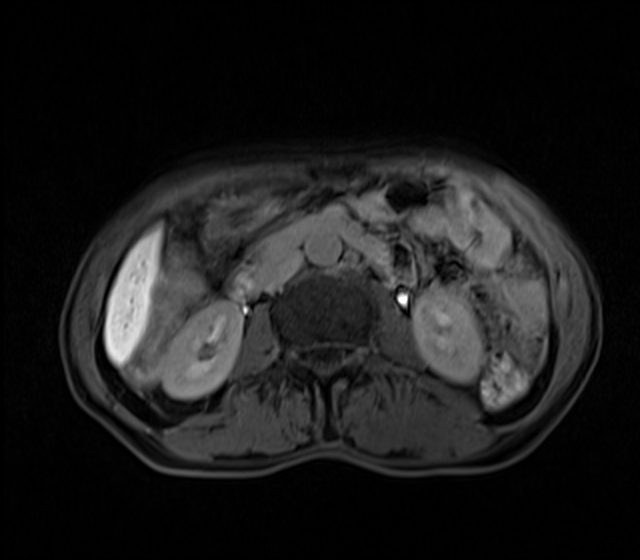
Gd-EOB-DTPA MRI, hepatobiliary phase, before liver resection, transverse slice.
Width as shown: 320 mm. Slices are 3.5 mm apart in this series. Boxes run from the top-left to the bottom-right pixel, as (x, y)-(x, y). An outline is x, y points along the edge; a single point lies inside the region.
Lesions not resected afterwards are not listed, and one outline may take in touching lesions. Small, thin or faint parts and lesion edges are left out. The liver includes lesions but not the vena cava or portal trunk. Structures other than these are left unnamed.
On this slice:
- Liver: outline (158, 222) (163, 229) (157, 246) (157, 269) (147, 294) (145, 333) (135, 351) (123, 363) (116, 363) (106, 347) (106, 318) (112, 290) (132, 248)
- Right back muscle group (paraspinal): outline (252, 384) (260, 398) (269, 396) (274, 404) (305, 392) (315, 420) (305, 428) (305, 443) (296, 441) (277, 451) (211, 453) (190, 453) (172, 445) (174, 432) (221, 428) (238, 409) (236, 398) (245, 396)
- Left back muscle group (paraspinal): (338, 382)-(489, 455)
No lesion that was later resected is cut by this slice.